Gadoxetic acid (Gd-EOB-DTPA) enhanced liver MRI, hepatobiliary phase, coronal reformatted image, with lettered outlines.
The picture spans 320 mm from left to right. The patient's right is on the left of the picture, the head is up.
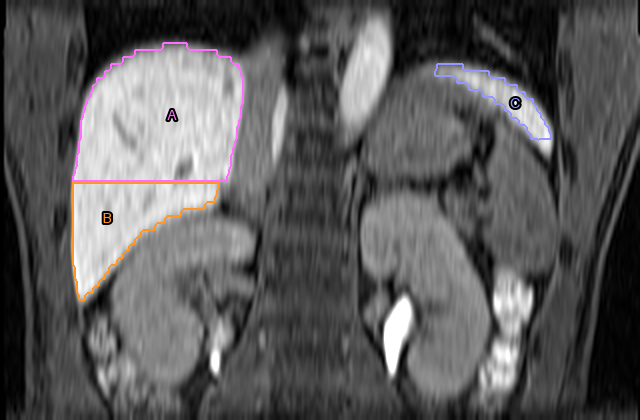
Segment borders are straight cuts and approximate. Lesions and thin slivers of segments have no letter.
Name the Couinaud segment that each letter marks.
A: segment VII (right posterior section, superior)
B: segment VI (right posterior section, inferior)
C: segment II (left lateral section, superior)